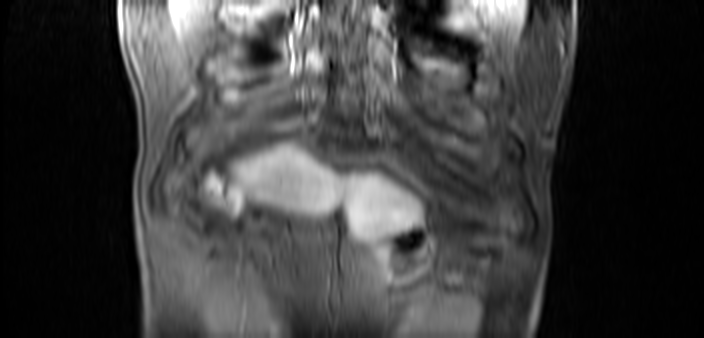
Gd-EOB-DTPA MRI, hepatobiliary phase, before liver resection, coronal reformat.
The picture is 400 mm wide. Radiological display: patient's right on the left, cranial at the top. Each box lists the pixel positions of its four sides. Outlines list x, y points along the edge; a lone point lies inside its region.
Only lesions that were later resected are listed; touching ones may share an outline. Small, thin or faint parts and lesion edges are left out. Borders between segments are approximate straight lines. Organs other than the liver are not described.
Couinaud segment III is seen at left=336, top=180, right=425, bottom=237. Couinaud segment IV lies at left=238, top=143, right=339, bottom=216.